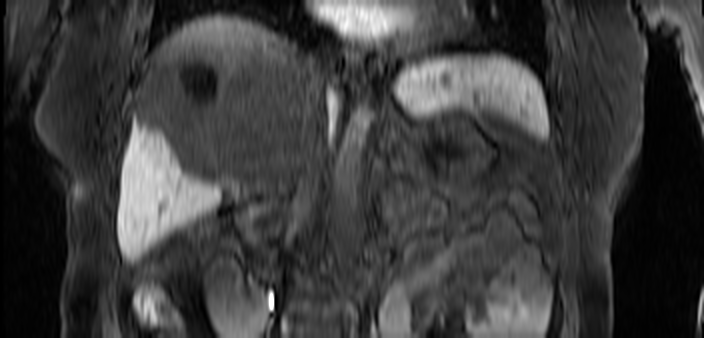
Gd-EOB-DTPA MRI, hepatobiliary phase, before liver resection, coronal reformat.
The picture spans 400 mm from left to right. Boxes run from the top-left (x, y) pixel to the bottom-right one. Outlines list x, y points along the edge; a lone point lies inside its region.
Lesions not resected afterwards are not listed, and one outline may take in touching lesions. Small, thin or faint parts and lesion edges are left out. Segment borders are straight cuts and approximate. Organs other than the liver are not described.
Segment I lies at (332, 104). Segment II: outline 455,53 502,53 522,63 541,85 547,101 547,135 535,136 517,126 510,115 479,105 476,99 459,99 456,105 441,105 438,110 411,110 398,98 398,80 411,63 452,58. Segment VI is seen at outline 127,142 313,146 293,172 285,175 286,189 259,194 256,200 228,200 226,205 217,205 210,216 194,216 182,226 173,226 145,249 142,258 131,263 122,257 116,220. Segment VII is seen at outline 201,16 244,16 247,21 270,26 283,38 287,51 313,75 315,104 321,111 315,133 318,142 128,141 134,91 144,77 142,70 148,59 169,37. Liver lesion: outline 203,16 236,16 276,32 313,75 323,112 315,141 283,188 256,200 229,200 214,194 214,184 187,184 192,175 180,172 162,138 143,136 134,125 134,91 148,59, in segment VII with extension into segment VI, longest diameter 109 mm here, hypointense relative to the liver.